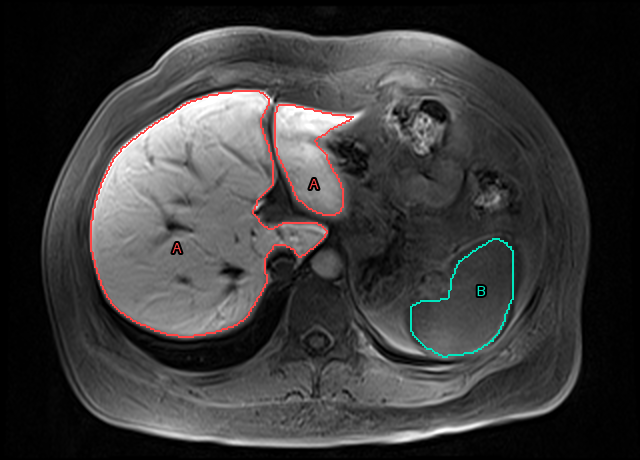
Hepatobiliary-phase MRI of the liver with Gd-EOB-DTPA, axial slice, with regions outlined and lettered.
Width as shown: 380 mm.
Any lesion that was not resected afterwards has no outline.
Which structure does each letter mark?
A: liver
B: spleen